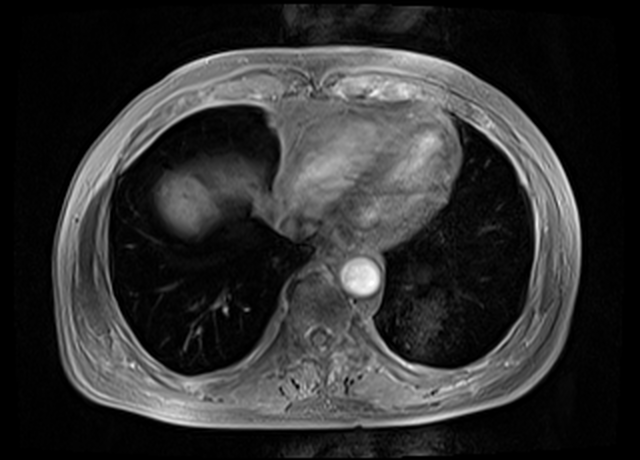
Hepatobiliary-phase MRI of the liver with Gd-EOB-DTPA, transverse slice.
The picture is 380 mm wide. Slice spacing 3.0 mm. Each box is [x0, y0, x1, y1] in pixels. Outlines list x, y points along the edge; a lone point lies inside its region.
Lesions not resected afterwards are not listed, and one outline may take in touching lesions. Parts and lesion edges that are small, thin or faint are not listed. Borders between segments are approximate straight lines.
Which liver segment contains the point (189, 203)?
Couinaud segment VIII.
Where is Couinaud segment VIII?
[162, 176, 235, 229].
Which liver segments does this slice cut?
Couinaud segment VIII.